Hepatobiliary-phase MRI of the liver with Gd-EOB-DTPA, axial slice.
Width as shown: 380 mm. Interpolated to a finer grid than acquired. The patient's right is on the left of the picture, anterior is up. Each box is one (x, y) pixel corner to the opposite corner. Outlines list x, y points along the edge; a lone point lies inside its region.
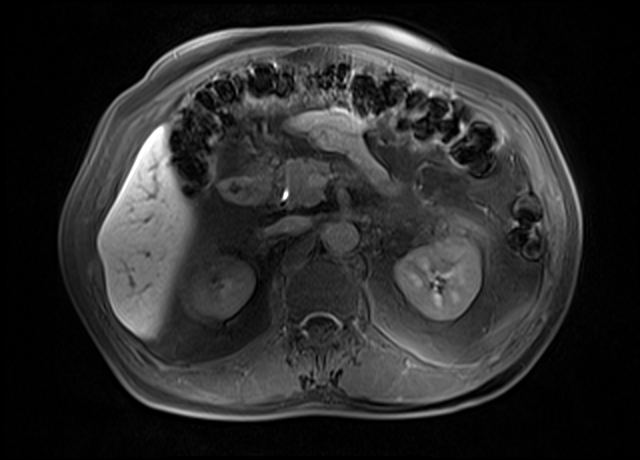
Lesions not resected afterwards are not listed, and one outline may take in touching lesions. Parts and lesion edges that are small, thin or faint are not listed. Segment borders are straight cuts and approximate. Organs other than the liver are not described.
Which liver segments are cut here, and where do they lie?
S5 is seen at outline 158,128 165,134 169,171 191,212 189,233 102,233 104,220 112,209 144,142. S6 lies at outline 100,232 110,236 187,236 171,278 161,323 151,337 136,335 112,309 98,249.
No resected lesion lies on this slice.